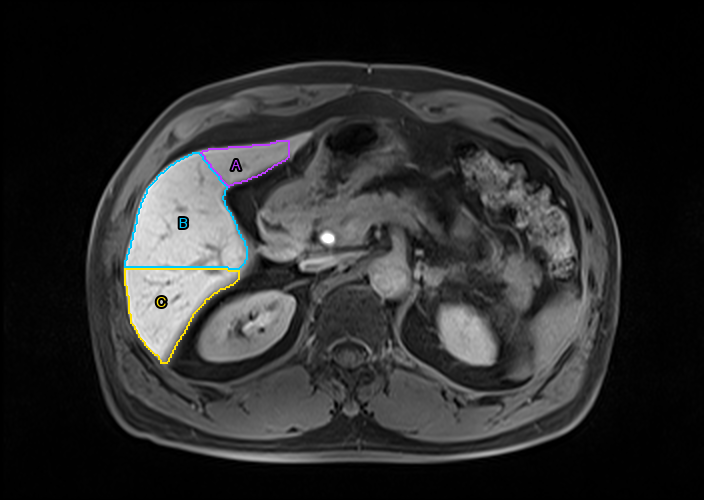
Preoperative liver MRI, hepatobiliary phase (gadoxetate), transverse slice, with regions outlined and lettered.
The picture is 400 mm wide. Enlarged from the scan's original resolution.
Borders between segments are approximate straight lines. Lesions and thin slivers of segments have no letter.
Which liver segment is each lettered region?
A: segment IV
B: segment V
C: segment VI